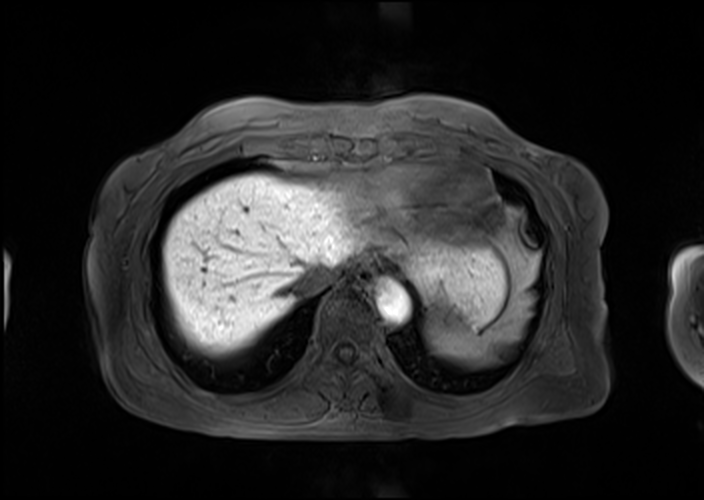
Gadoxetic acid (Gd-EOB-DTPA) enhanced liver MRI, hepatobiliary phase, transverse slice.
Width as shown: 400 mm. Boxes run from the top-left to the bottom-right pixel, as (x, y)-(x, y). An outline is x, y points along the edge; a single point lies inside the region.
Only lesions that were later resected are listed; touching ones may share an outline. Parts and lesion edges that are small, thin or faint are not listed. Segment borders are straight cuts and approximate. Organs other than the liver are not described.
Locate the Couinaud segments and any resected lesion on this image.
Segment II is seen at (334, 236) and (473, 282). Segment IV lies at (274, 217). Segment VII lies at (220, 326). Segment VIII lies at (201, 266).
This slice passes through no resected lesion.